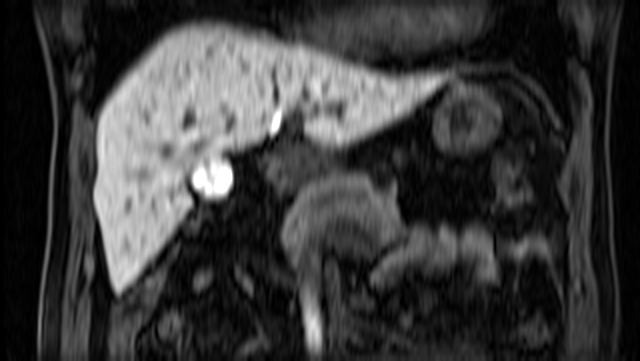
Gadoxetic acid (Gd-EOB-DTPA) enhanced liver MRI, hepatobiliary phase, coronal reformat.
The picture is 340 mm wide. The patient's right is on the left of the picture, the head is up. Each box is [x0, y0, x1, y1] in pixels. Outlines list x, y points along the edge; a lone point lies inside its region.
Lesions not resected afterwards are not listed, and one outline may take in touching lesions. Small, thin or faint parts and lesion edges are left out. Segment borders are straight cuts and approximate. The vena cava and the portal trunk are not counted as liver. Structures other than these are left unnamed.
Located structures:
- Liver: outline 179,23 228,23 269,45 312,45 343,62 378,68 385,79 442,73 445,83 430,101 413,106 360,146 313,146 291,112 256,146 203,151 181,163 191,207 119,298 110,286 94,207 96,114 118,74
No lesion that was later resected is cut by this slice.